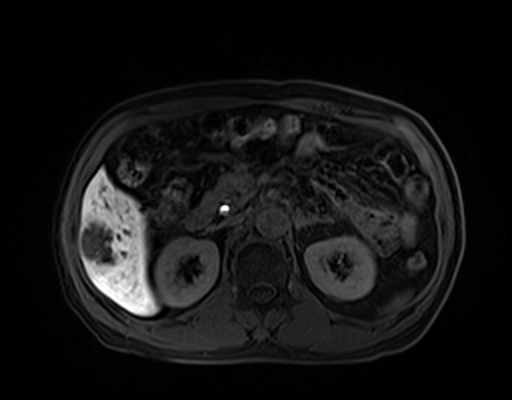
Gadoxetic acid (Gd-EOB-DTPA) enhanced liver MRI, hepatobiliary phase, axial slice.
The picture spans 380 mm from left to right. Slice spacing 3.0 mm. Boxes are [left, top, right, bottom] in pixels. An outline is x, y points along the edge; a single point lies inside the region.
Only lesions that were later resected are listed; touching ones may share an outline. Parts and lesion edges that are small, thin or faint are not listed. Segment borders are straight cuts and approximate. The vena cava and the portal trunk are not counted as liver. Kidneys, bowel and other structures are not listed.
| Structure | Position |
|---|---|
| liver | outline 100,170 103,170 114,190 133,200 143,220 145,283 155,304 155,311 149,315 140,315 126,309 106,295 88,275 78,243 78,230 82,223 82,204 86,190 |
| right back muscle group (paraspinal) | outline 216,308 231,310 233,315 229,321 234,324 238,321 236,316 240,310 255,312 257,327 245,328 245,345 180,345 154,333 162,328 189,326 198,316 205,316 |
| left back muscle group (paraspinal) | outline 296,306 313,306 314,310 325,314 331,320 332,326 345,326 369,332 369,339 353,347 288,347 278,341 278,332 268,327 268,314 279,312 287,316 291,322 |
| focal liver lesion | outline 92,222 105,222 113,230 113,249 119,256 119,261 115,265 98,265 82,255 82,232; located in segment V; measuring 36 mm on this slice; darker than the surrounding parenchyma |